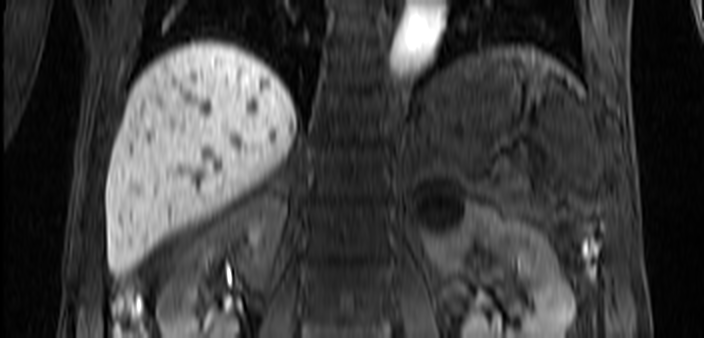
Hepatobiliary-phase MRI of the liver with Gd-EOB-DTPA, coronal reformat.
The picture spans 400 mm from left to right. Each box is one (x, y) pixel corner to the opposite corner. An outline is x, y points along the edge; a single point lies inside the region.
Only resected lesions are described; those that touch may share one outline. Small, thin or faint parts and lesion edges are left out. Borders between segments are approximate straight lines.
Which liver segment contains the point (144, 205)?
Segment 6.
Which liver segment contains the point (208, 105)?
Segment 7.
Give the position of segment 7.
Outline 185,42 232,42 235,48 245,48 247,53 269,64 271,72 287,91 297,122 285,157 276,168 108,168 130,85 149,63 154,63 170,48 182,48.
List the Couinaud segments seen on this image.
Segments 6 and 7.